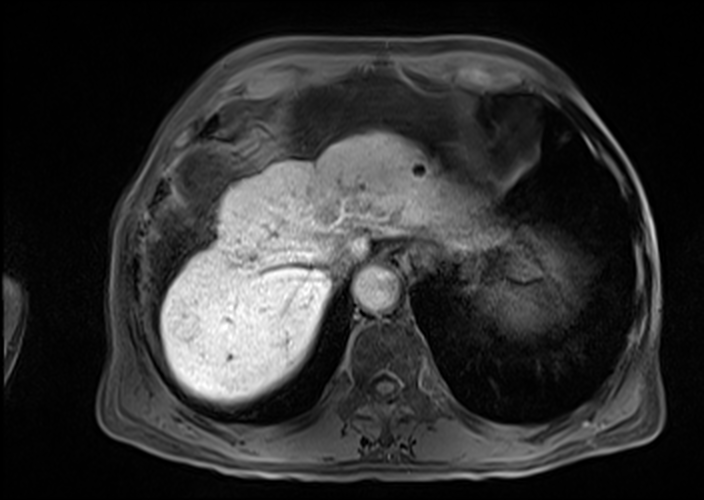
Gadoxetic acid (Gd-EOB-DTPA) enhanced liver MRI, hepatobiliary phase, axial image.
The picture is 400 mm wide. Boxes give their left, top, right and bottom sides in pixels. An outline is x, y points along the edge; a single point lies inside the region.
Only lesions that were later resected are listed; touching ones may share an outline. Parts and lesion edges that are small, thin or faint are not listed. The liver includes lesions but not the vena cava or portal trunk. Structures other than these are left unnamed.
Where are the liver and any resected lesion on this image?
The liver is seen at outline (374, 130) (405, 140) (456, 184) (487, 194) (495, 217) (507, 228) (505, 239) (464, 249) (427, 231) (348, 231) (323, 261) (309, 266) (325, 276) (329, 289) (305, 355) (285, 377) (251, 397) (229, 401) (186, 387) (166, 355) (162, 308) (186, 264) (216, 243) (224, 196) (272, 164) (315, 164) (330, 146) and box left=346, top=234, right=367, bottom=257.
No lesion that was later resected is cut by this slice.